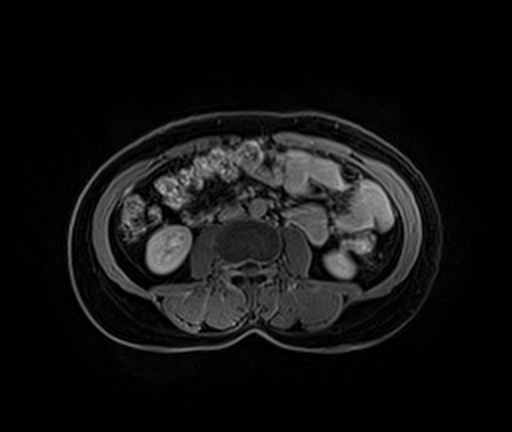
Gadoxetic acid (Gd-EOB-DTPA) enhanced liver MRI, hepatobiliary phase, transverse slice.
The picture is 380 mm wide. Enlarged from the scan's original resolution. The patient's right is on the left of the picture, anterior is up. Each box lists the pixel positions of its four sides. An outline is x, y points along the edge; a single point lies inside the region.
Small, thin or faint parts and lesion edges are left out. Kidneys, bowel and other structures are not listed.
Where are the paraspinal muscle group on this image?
The right paraspinal muscle group lies at left=166, top=290, right=247, bottom=333. The left paraspinal muscle group lies at left=260, top=290, right=341, bottom=329.